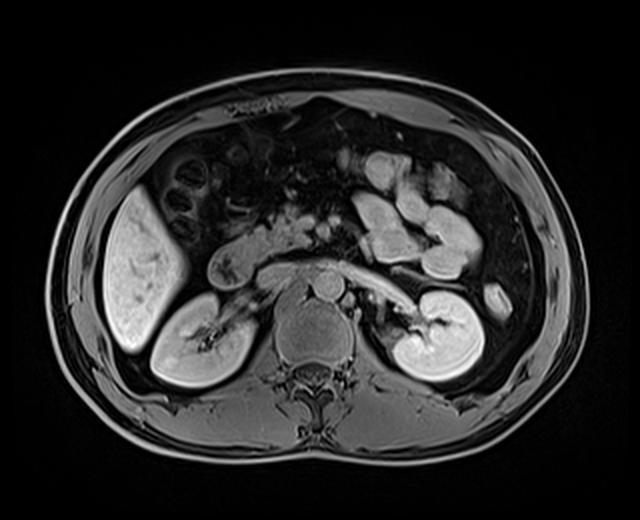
Hepatobiliary-phase MRI of the liver with Gd-EOB-DTPA, transverse slice.
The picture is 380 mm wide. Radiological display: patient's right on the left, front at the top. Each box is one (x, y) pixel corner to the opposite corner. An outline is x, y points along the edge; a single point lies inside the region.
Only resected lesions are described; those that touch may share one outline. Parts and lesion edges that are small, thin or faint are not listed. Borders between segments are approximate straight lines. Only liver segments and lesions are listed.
{"segment V (right anterior section, inferior)": "(104, 190) to (181, 305)", "segment VI (right posterior section, inferior)": "(106, 302) to (165, 349)"}
This slice passes through no resected lesion.